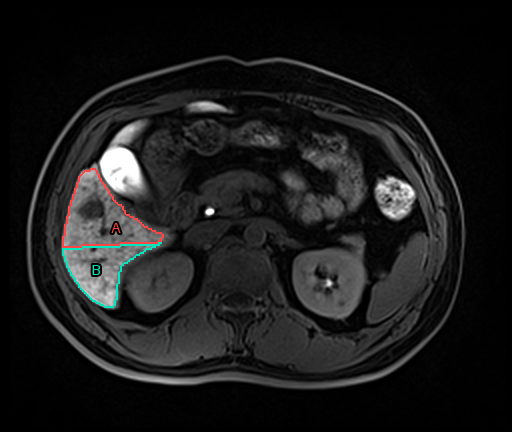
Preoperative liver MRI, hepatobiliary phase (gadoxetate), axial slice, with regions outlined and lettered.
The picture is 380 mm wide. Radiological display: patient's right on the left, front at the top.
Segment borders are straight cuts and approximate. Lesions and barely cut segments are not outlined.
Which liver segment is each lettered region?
A: segment 5
B: segment 6